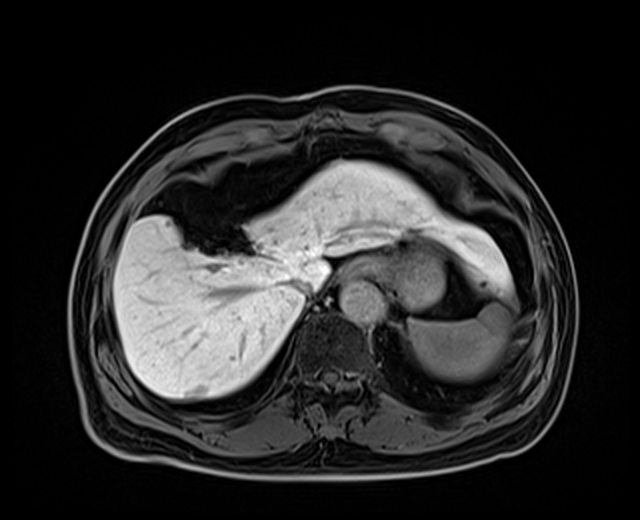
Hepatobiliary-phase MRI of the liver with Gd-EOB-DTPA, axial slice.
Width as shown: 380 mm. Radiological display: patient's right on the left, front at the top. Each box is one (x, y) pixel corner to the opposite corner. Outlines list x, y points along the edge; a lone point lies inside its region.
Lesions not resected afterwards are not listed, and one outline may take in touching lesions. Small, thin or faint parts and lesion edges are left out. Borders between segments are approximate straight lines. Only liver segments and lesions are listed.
{"segment I": "outline 314,258 323,258 329,264 329,275 317,289 314,289 309,283 294,277 294,270 296,268", "segment II": "outline 334,162 367,162 387,168 421,190 442,216 473,226 489,236 511,274 513,299 508,301 484,289 470,264 455,249 421,229 410,229 397,239 375,247 322,257 306,184", "segment IV": "outline 306,186 321,257 314,257 292,269 283,261 260,251 246,228 254,220 279,210", "segment VII": "outline 276,284 289,284 303,296 303,301 273,355 243,385 221,395 182,399 150,389 132,371 118,327 120,316", "segment VIII": "outline 148,216 169,218 184,248 199,250 206,256 253,256 256,252 263,252 289,266 293,277 287,283 214,295 118,317 114,307 114,274 118,258 132,224"}
No lesion that was later resected is cut by this slice.